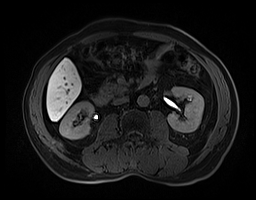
Preoperative liver MRI, hepatobiliary phase (gadoxetate), transverse slice.
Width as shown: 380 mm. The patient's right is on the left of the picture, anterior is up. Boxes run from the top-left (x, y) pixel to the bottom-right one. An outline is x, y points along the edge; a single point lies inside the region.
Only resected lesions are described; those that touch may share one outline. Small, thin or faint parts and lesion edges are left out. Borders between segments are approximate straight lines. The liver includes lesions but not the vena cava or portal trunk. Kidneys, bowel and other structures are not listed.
The liver is seen at (47, 58) to (80, 120). The right paraspinal muscle group occupies (82, 146) to (129, 171). The left paraspinal muscle group lies at (137, 145) to (186, 176).
No lesion that was later resected is cut by this slice.